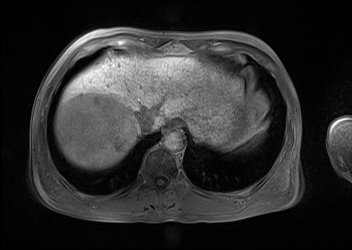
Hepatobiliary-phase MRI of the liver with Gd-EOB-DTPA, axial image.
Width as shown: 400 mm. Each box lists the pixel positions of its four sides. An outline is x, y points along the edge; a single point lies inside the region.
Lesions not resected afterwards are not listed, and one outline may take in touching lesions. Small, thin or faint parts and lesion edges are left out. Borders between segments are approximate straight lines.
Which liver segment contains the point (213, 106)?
Segment 2.
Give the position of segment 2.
Outline (174, 58) (192, 59) (207, 69) (217, 72) (225, 79) (239, 79) (242, 82) (244, 108) (241, 121) (238, 128) (231, 133) (226, 140) (201, 139) (193, 133) (188, 123) (179, 116) (164, 116) (157, 112) (156, 108) (170, 59).
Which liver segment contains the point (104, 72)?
Segment 8.
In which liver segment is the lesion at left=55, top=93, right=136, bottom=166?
Segment 7.
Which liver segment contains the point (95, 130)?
Segment 7.
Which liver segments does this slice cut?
Segments 1, 2, 4, 7 and 8.